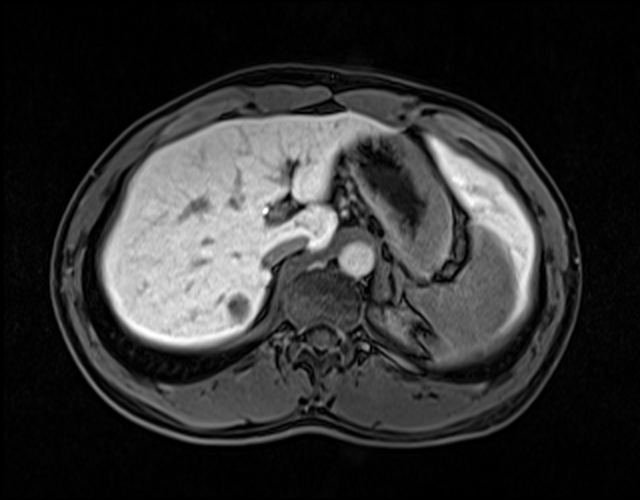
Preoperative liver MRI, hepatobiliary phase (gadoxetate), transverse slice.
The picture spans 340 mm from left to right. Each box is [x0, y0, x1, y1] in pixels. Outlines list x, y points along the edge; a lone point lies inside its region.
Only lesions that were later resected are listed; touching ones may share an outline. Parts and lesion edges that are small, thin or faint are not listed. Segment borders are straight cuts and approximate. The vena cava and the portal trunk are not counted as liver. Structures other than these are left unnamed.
The liver lies at outline 340,112 367,116 385,129 362,135 335,152 325,191 317,202 335,214 331,239 312,249 305,239 294,237 263,254 261,265 269,279 257,311 243,329 211,343 174,345 140,335 116,313 104,283 104,250 134,176 156,150 224,120 and outline 432,140 450,154 467,160 491,176 523,216 531,238 531,259 523,295 520,293 512,244 484,225 462,199 446,175. The spleen is seen at outline 480,230 485,230 509,258 515,276 515,303 509,317 491,335 474,341 473,345 456,347 410,303 410,290 453,288 470,267 472,258 478,255. The liver lesion occupies outline 238,292 241,292 246,298 249,298 249,301 251,302 251,313 243,323 232,325 228,321 226,302 230,299 232,294 237,294, in Couinaud segment VII, measuring 18 mm on this slice, hypointense to the surrounding liver.